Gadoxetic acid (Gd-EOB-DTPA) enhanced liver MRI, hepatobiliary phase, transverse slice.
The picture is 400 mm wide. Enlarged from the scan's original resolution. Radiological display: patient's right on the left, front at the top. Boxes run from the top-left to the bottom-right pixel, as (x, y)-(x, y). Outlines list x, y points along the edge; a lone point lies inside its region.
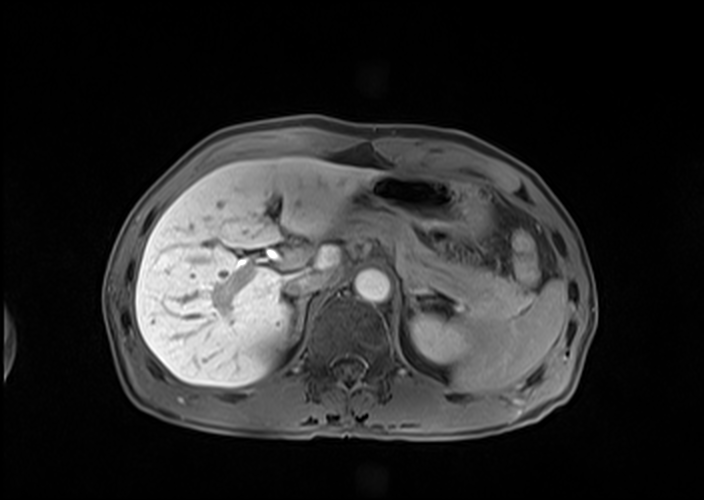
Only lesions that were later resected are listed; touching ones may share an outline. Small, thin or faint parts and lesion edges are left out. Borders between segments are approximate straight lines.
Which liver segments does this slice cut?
Segments I, III, IV, V and VI.
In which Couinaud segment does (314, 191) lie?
Segment III.
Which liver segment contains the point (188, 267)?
Segment V.
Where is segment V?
Outline (176, 202) (241, 246) (241, 249) (233, 250) (240, 262) (275, 272) (279, 276) (277, 293) (140, 327) (136, 317) (136, 280) (144, 248) (158, 222).
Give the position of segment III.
Outline (292, 156) (375, 170) (381, 175) (377, 181) (348, 195) (323, 239) (316, 239) (288, 231) (282, 223) (286, 160).
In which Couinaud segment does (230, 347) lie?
Segment VI.